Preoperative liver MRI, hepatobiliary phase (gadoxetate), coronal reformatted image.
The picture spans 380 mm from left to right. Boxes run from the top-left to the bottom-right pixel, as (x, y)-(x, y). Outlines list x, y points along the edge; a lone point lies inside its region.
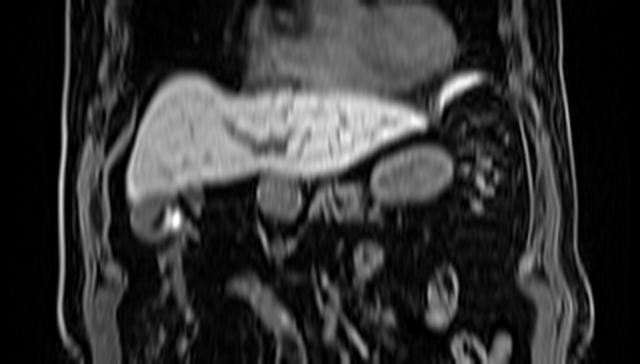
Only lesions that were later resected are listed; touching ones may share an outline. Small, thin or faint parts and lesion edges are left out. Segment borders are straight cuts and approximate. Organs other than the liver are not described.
Findings:
- Segment II: outline (276, 86) (284, 86) (287, 91) (316, 91) (319, 96) (392, 96) (395, 101) (416, 106) (421, 116) (429, 117) (431, 125) (413, 130) (411, 135) (399, 135) (396, 141) (287, 141) (286, 137) (292, 135) (292, 107) (286, 92) and outline (455, 71) (484, 71) (485, 79) (481, 80) (478, 85) (469, 85) (460, 95) (453, 95) (449, 104) (443, 105) (439, 110) (438, 92) (444, 89) (442, 84) (444, 77) (452, 76)
- Segment III: outline (285, 141) (391, 142) (391, 145) (384, 151) (373, 151) (366, 161) (359, 161) (344, 176) (319, 176) (316, 181) (305, 181) (302, 186) (257, 186) (262, 177) (274, 175) (270, 170) (272, 158) (280, 155) (276, 142)
- Segment IV: outline (180, 71) (200, 71) (210, 76) (229, 96) (256, 96) (257, 86) (275, 86) (285, 92) (291, 107) (291, 135) (275, 142) (277, 155) (271, 158) (269, 168) (272, 176) (247, 176) (226, 186) (203, 186) (182, 175)
- Segment V: outline (126, 167) (181, 167) (181, 175) (187, 181) (173, 198) (174, 206) (165, 206) (162, 211) (129, 211) (124, 200)
- Segment VIII: outline (175, 71) (179, 71) (181, 166) (126, 166) (128, 147) (138, 122) (160, 82)
No lesion that was later resected is cut by this slice.